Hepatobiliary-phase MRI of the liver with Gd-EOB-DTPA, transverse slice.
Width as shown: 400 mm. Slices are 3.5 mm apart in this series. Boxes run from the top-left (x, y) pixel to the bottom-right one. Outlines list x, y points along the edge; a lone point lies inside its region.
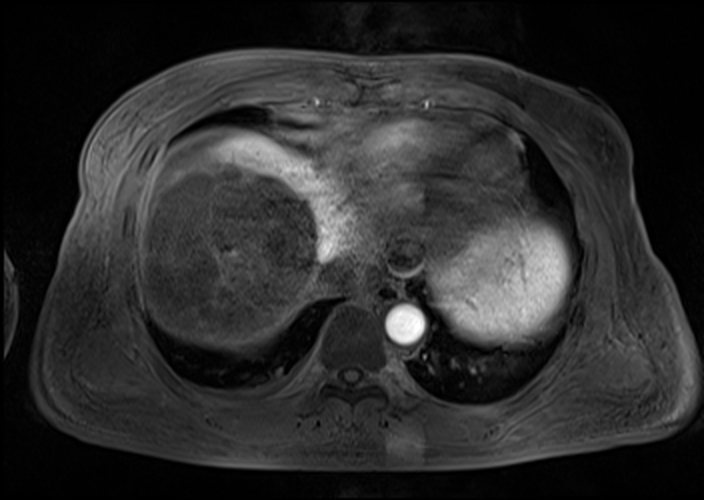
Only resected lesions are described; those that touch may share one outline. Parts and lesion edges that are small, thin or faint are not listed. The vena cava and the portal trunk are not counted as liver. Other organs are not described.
The liver lies at (142, 136) to (347, 349) and (434, 226) to (569, 341). The lesion lies at (142, 158) to (317, 341), 109 mm across on this slice, hypointense relative to the liver.